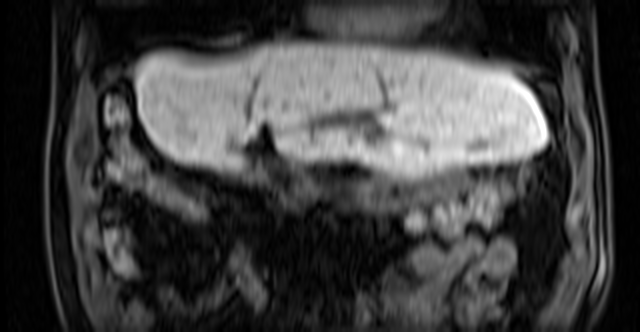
Hepatobiliary-phase MRI of the liver with Gd-EOB-DTPA, coronal reformat.
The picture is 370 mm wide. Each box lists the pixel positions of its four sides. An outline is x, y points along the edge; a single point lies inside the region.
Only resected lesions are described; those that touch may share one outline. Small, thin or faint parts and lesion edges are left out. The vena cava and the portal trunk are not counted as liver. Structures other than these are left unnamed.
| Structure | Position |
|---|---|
| liver | left=138, top=42, right=547, bottom=175 |
| focal liver lesion | left=226, top=125, right=243, bottom=160; 22 mm across on this slice |